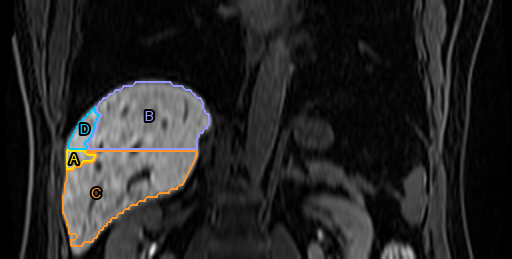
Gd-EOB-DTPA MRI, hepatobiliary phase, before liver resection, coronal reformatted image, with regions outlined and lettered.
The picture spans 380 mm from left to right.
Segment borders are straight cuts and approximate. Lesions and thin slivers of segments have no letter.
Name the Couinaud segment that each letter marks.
A: segment V
B: segment VII
C: segment VI
D: segment VIII